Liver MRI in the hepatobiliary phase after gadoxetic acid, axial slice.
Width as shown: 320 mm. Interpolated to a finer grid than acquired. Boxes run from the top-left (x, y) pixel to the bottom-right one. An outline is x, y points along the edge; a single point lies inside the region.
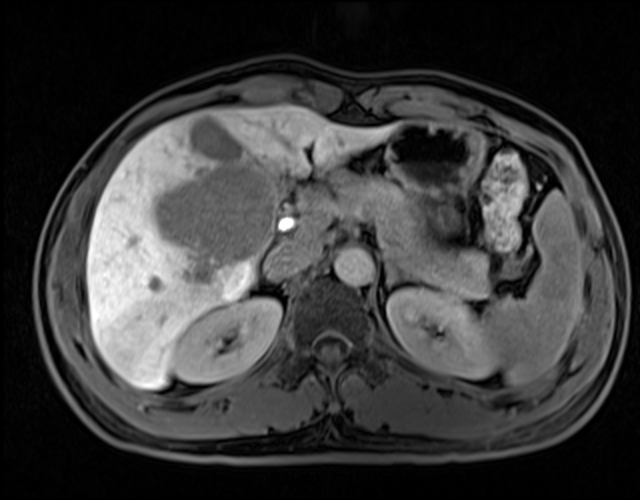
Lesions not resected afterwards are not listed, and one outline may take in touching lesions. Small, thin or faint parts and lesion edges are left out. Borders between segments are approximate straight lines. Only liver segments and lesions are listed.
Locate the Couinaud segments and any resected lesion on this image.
Segment III is seen at (332, 141). Segment IV lies at (276, 137). Segment V: (189, 203). Segment VI lies at (135, 326). The liver lesion lies at (152, 116) to (277, 285), located in segment V, 86 mm across on this slice, hypointense to the surrounding liver.